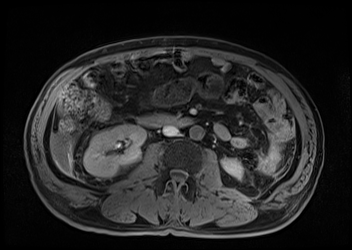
Preoperative liver MRI, hepatobiliary phase (gadoxetate), axial image.
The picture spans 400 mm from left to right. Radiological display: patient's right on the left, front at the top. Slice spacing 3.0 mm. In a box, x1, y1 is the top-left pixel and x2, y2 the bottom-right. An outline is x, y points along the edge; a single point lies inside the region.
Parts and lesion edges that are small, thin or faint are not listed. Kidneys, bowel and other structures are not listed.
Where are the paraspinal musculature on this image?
The right paraspinal musculature lies at outline 140,185 142,188 151,190 154,197 163,195 167,202 164,216 162,218 156,217 157,225 154,225 138,214 133,215 133,222 113,222 102,215 99,207 106,199 132,191 133,188. Left paraspinal musculature: outline 200,198 236,201 248,205 254,213 248,221 235,226 217,227 216,221 212,219 189,227 189,223 182,221 180,217 180,210 177,207 178,201 183,199 187,203 192,204.